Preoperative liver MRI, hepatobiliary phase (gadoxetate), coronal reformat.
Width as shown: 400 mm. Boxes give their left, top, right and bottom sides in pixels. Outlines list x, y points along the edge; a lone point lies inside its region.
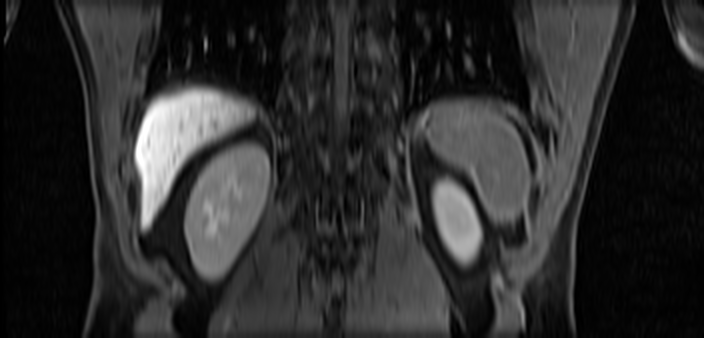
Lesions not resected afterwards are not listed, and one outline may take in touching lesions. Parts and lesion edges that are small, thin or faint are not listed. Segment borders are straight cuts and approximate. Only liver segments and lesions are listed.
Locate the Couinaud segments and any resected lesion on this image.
S6 is seen at (158, 160). S7: (185, 113).
No lesion that was later resected is cut by this slice.